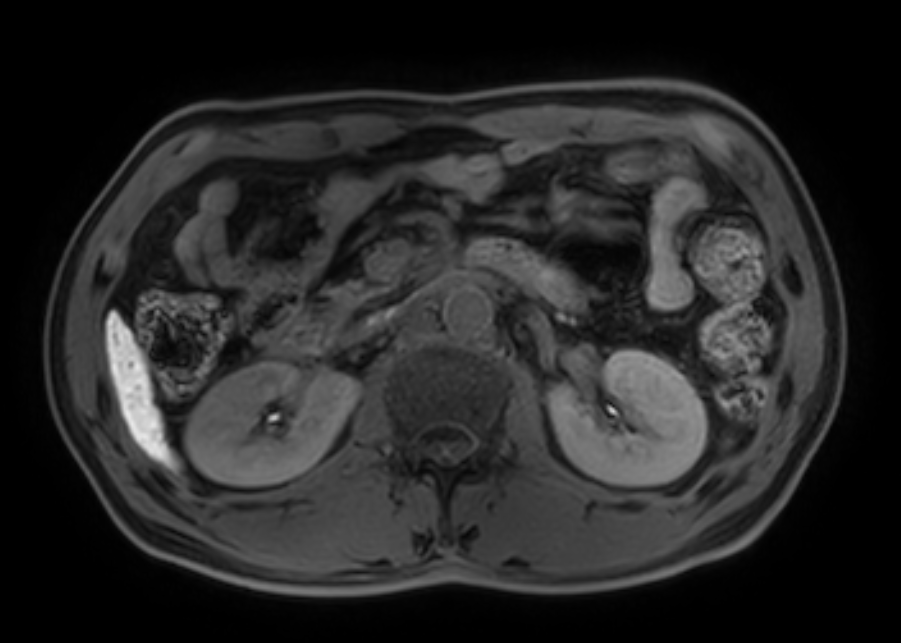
Preoperative liver MRI, hepatobiliary phase (gadoxetate), axial slice.
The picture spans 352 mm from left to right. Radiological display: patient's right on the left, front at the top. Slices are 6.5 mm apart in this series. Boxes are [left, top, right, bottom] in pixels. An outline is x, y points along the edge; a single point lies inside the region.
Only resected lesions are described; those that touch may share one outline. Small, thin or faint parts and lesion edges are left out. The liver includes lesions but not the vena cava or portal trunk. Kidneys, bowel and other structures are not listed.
The liver occupies outline 112,315 126,327 139,354 150,402 157,413 168,453 164,460 145,450 132,433 124,415 108,351 107,322. The right back muscle group (paraspinal) is seen at [216, 481, 439, 569]. Left back muscle group (paraspinal): [457, 483, 670, 566].
No resected lesion lies on this slice.